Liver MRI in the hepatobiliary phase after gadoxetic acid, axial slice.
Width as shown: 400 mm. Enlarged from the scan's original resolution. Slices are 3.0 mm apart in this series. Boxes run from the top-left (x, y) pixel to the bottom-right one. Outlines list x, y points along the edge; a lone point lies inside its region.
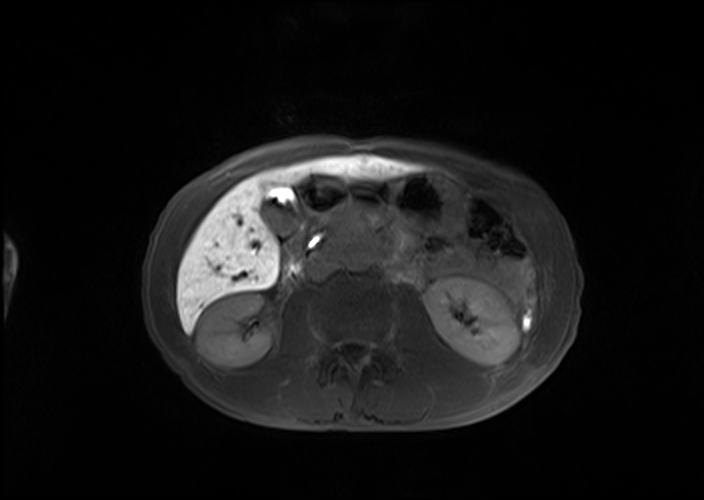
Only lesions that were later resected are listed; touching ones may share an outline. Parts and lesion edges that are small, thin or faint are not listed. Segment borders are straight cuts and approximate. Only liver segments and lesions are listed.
Segment 3 lies at outline 336,156 373,156 409,164 413,166 413,171 381,177 354,177 330,175 312,169 314,160. Segment 4 lies at outline 308,160 313,161 311,162 311,167 307,170 307,173 304,173 299,177 290,177 287,181 266,181 262,175 264,172 281,170 284,166 289,166 290,164 295,164 296,162 307,162. Segment 5 occupies outline 256,174 261,174 265,180 259,188 259,213 275,236 279,263 186,251 194,232 218,200. Segment 6: outline 186,252 279,264 279,269 273,283 265,289 218,295 195,316 191,331 186,331 180,321 176,297 180,262.
No resected lesion lies on this slice.